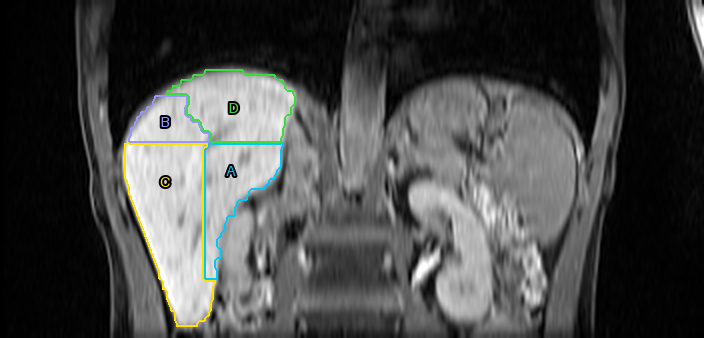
Gd-EOB-DTPA MRI, hepatobiliary phase, before liver resection, coronal reformatted image, with regions outlined and lettered.
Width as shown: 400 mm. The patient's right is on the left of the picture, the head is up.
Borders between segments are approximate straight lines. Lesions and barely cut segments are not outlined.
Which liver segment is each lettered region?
A: segment VI (right posterior section, inferior)
B: segment VIII (right anterior section, superior)
C: segment V (right anterior section, inferior)
D: segment VII (right posterior section, superior)